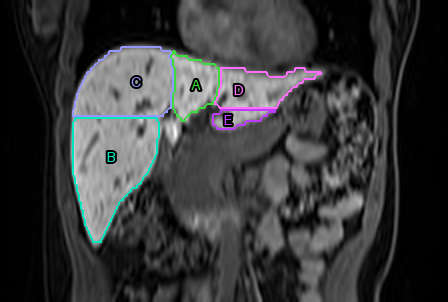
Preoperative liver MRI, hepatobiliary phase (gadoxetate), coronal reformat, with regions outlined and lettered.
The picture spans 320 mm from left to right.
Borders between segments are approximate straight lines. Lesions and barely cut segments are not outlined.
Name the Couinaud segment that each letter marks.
A: segment IV
B: segment V
C: segment VIII
D: segment II
E: segment III